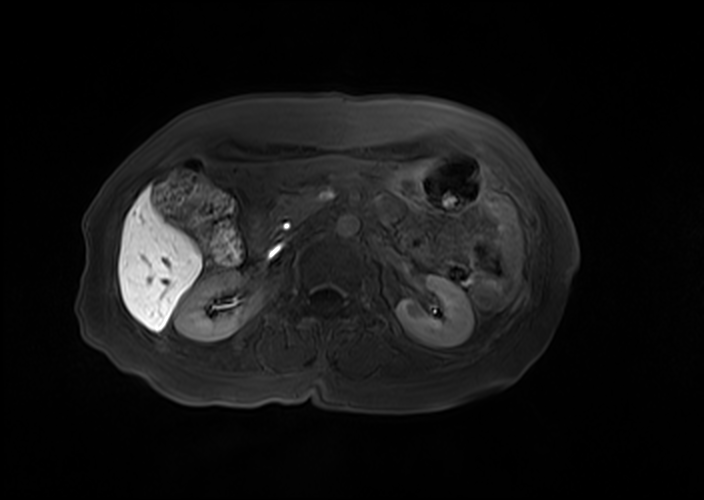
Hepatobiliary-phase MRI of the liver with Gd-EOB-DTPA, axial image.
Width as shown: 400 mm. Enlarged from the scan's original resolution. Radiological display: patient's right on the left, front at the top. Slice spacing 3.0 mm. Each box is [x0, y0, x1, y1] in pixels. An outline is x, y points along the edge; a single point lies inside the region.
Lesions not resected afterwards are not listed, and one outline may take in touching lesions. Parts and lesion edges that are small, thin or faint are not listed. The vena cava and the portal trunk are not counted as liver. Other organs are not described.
The liver lies at [118, 184, 201, 331]. The right back muscle group (paraspinal) is seen at (272, 351). Left back muscle group (paraspinal): (370, 353).
No lesion that was later resected is cut by this slice.